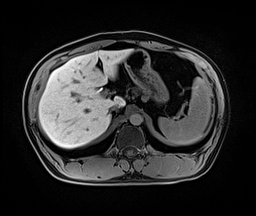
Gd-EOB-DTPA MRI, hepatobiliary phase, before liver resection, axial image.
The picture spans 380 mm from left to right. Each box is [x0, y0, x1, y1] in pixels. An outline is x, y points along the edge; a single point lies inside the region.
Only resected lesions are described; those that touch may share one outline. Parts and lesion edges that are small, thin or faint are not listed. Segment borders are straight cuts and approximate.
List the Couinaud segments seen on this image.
Segments 1, 3, 4, 7 and 8.
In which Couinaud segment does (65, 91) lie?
Segment 8.
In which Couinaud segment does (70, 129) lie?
Segment 7.
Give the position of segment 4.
Outline 96,51 97,51 98,57 95,66 102,72 104,72 106,76 106,82 95,88 62,66 75,57 89,54.